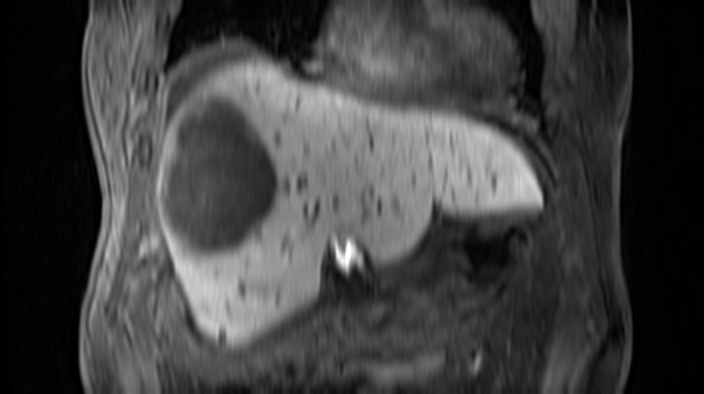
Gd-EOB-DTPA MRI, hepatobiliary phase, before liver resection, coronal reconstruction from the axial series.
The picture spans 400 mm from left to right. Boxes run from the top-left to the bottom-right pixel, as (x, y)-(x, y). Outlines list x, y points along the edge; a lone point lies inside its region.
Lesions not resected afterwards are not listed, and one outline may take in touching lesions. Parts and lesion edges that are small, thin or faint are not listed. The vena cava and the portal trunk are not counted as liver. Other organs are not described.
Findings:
- Liver: outline (217, 37) (250, 37) (283, 74) (322, 80) (361, 105) (478, 117) (519, 143) (537, 173) (543, 207) (441, 214) (434, 197) (421, 244) (410, 258) (380, 270) (360, 233) (327, 233) (318, 301) (307, 301) (242, 350) (209, 344) (158, 226) (152, 180) (166, 118) (190, 90) (192, 75) (210, 66) (204, 54) (188, 50)
- Hepatic lesion: (160, 92)-(281, 258); 97 mm across on this slice; hypointense relative to the liver